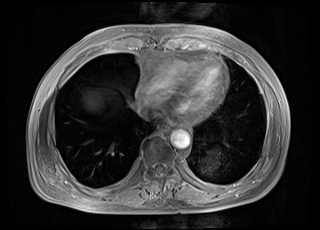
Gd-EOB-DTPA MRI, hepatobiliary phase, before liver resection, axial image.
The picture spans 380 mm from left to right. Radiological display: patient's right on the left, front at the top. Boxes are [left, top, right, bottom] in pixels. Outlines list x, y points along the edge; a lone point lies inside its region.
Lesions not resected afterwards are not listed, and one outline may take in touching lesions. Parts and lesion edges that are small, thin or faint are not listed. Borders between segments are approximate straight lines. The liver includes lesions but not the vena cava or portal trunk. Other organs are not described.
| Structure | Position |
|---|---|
| liver | (93, 100) |
This slice passes through no resected lesion.